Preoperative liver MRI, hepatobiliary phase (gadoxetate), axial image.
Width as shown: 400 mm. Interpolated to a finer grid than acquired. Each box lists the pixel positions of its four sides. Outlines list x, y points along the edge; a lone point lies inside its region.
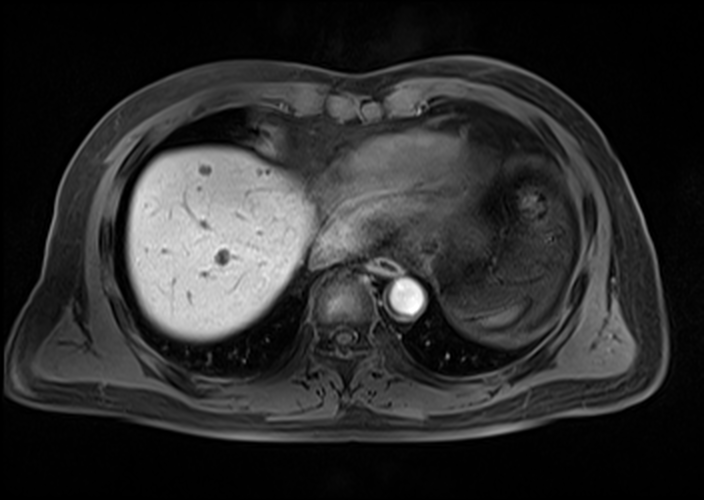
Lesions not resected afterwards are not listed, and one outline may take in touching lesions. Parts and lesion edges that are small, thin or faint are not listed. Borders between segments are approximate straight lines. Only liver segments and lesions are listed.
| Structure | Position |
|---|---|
| Couinaud segment IV | outline (206, 146) (247, 152) (276, 172) (289, 176) (303, 190) (313, 204) (313, 233) (305, 251) (278, 241) (150, 171) (150, 164) (160, 154) |
| Couinaud segment VII | outline (278, 274) (289, 277) (257, 315) (243, 325) (213, 337) (186, 337) (174, 333) (162, 327) (140, 301) (146, 296) |
| Couinaud segment VIII | outline (148, 170) (301, 252) (301, 263) (293, 273) (145, 297) (136, 295) (128, 269) (128, 218) (134, 190) |
This slice passes through no resected lesion.